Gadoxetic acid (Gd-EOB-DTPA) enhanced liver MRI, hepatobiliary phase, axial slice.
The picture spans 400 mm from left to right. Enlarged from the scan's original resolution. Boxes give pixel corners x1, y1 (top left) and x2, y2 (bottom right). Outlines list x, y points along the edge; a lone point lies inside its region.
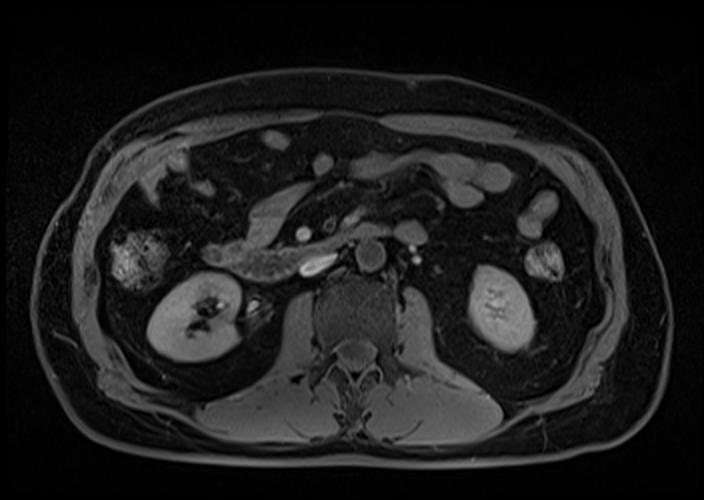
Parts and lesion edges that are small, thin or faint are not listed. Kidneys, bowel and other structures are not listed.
The right back muscle group (paraspinal) is seen at outline 308,374 311,374 310,388 318,384 333,384 337,388 341,411 335,416 339,427 333,435 309,439 248,439 210,427 200,417 200,412 210,404 241,400 284,384 299,384. The left back muscle group (paraspinal) is seen at outline 412,378 487,396 499,406 499,419 481,435 459,441 398,441 378,437 372,433 370,425 374,414 371,411 364,413 366,392 374,384 395,386 398,380.